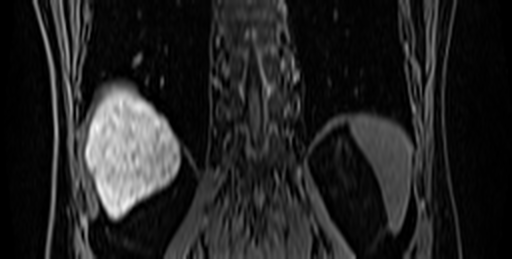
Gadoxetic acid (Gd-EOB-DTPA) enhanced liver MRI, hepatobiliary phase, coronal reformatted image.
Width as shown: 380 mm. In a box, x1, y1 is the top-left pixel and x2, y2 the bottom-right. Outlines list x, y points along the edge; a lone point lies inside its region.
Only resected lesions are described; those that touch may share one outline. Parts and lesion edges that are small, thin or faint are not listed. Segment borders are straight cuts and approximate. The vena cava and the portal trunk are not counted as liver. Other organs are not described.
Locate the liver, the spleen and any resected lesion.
The liver lies at x1=86 y1=89 x2=179 y2=218. The spleen is seen at outline 357,117 388,121 405,138 411,184 407,201 401,203 403,217 398,234 394,233 386,217 380,175 366,160 350,132.
No resected lesion lies on this slice.